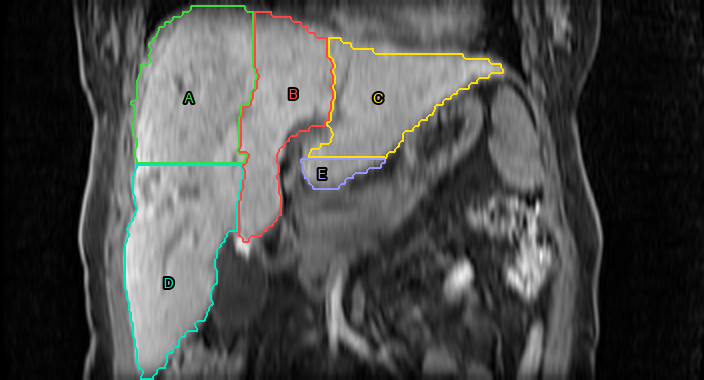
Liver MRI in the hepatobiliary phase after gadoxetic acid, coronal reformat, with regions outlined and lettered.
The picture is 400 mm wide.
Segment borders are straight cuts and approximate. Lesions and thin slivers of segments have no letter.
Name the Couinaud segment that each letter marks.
A: segment VIII
B: segment IV
C: segment II
D: segment V
E: segment III